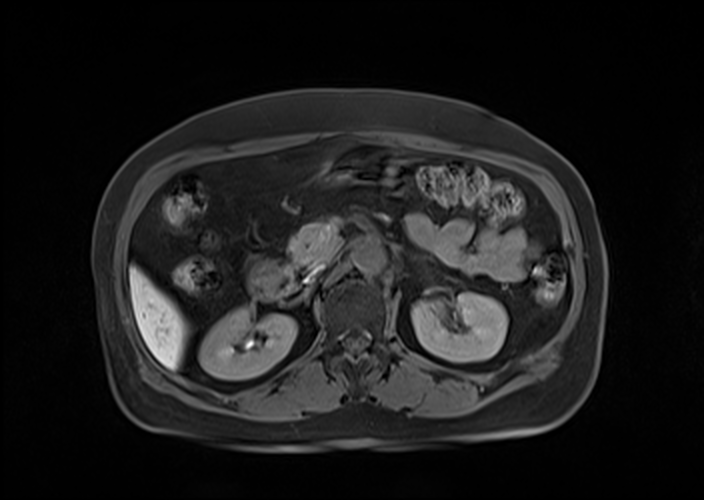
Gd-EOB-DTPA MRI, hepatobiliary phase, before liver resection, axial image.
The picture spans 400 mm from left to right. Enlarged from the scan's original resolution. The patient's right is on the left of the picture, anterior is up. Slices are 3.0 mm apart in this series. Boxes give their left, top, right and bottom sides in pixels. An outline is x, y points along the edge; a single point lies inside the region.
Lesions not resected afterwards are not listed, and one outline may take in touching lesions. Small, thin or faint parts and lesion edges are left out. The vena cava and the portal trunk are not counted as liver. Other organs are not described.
The liver lies at left=130, top=270, right=183, bottom=367. The right paraspinal muscle group is seen at left=236, top=366, right=349, bottom=417. The left paraspinal muscle group is seen at left=362, top=364, right=475, bottom=415.
No lesion that was later resected is cut by this slice.